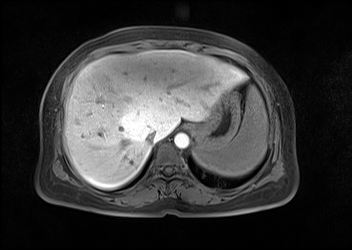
Gadoxetic acid (Gd-EOB-DTPA) enhanced liver MRI, hepatobiliary phase, axial slice.
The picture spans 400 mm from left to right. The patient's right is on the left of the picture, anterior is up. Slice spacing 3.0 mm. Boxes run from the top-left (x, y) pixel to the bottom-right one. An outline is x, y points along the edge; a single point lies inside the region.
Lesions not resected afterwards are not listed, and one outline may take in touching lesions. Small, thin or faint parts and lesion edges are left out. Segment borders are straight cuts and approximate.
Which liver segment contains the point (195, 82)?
Segment 2.
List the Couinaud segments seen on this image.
Segments 1, 2, 4, 7 and 8.
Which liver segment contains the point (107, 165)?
Segment 7.
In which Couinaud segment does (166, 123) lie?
Segment 1.